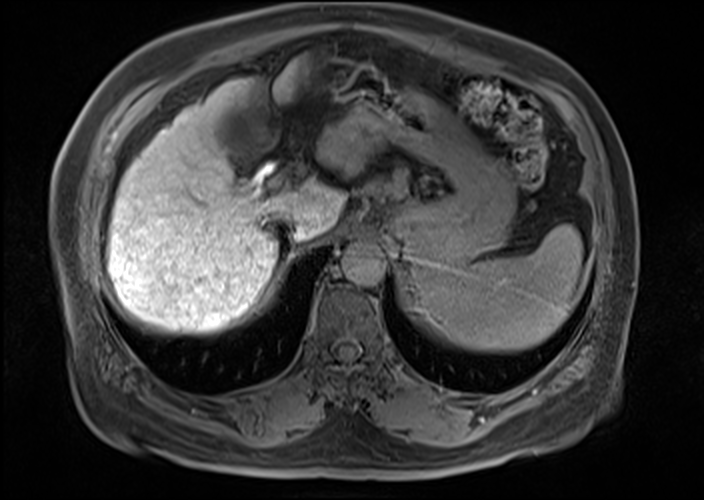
Gadoxetic acid (Gd-EOB-DTPA) enhanced liver MRI, hepatobiliary phase, axial slice.
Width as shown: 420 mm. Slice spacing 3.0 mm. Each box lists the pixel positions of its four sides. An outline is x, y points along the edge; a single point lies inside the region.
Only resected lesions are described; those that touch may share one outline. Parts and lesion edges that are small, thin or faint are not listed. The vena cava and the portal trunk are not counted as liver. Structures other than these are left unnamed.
{"liver": "outline (234, 78) (251, 78) (253, 89) (215, 126) (231, 191) (267, 210) (272, 200) (315, 178) (343, 190) (345, 199) (337, 223) (305, 241) (294, 237) (289, 217) (262, 215) (259, 229) (279, 244) (279, 253) (255, 303) (219, 331) (178, 333) (122, 307) (108, 273) (110, 212) (132, 160) (180, 112) (207, 102) and outline (302, 54) (307, 54) (305, 58) (305, 71) (299, 76) (295, 97) (290, 99) (285, 105) (280, 105) (274, 99) (272, 84) (278, 77) (278, 74) (283, 72) (294, 58) (299, 58)", "spleen": "outline (560, 226) (569, 226) (577, 234) (579, 261) (559, 321) (537, 341) (527, 345) (472, 345) (456, 339) (444, 322) (428, 311) (416, 289) (416, 278) (422, 274) (461, 274) (476, 266) (501, 262) (502, 258) (535, 254) (546, 236)"}